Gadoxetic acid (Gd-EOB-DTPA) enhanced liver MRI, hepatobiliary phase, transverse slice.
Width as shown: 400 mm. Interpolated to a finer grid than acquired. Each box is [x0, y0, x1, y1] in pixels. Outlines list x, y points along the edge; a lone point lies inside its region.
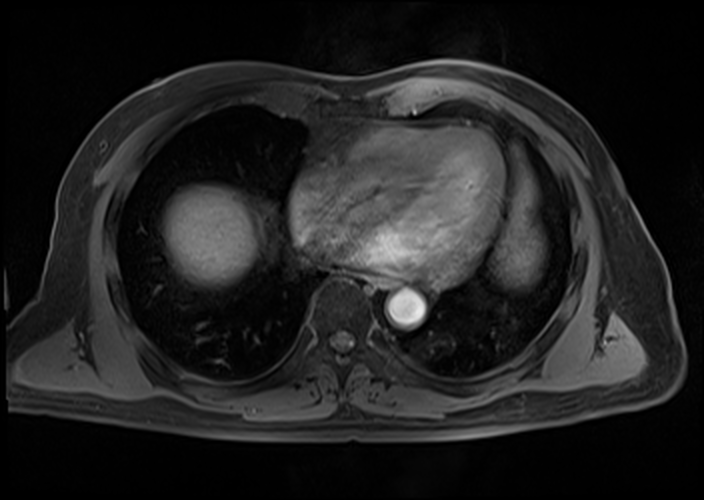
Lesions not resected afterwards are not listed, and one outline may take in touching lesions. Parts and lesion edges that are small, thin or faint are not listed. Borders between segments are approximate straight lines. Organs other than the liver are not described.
Segment 8 occupies [170, 188, 255, 275].